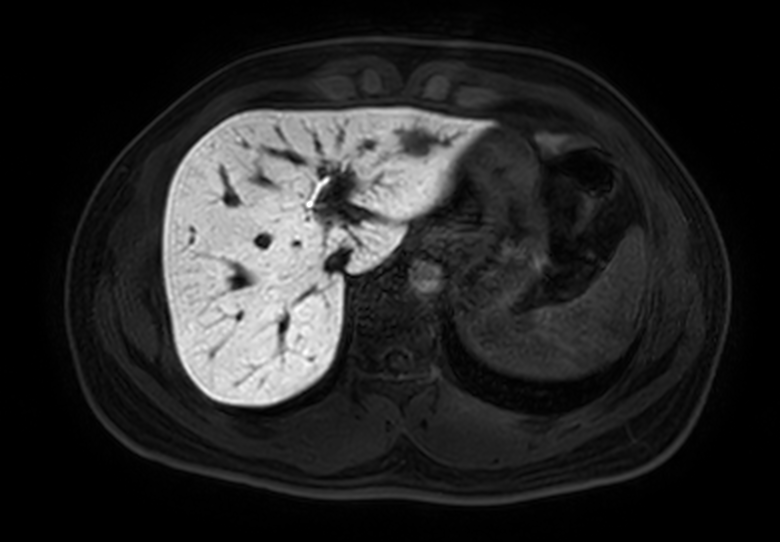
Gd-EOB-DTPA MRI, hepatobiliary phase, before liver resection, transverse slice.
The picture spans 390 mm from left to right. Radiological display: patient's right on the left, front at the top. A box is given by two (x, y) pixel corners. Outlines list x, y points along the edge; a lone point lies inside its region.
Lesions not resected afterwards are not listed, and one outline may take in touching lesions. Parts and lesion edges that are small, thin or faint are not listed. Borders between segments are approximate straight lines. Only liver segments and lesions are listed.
Segment I (caudate lobe) occupies (326, 222)-(405, 273). Segment III (left lateral section, inferior) is seen at (314, 108)-(493, 219). Segment IV (left medial section): outline (258, 110) (315, 114) (321, 169) (313, 172) (317, 174) (317, 183) (305, 198) (305, 209) (202, 137) (202, 132) (222, 120). Segment VII (right posterior section, superior) lies at (164, 260)-(343, 403). Segment VIII (right anterior section, superior): outline (200, 136) (309, 212) (325, 234) (325, 249) (331, 257) (164, 289) (160, 265) (162, 212) (172, 176). The liver lesion occupies (400, 130)-(429, 155), lying in segment III, measuring 16 mm on this slice, darker than the surrounding parenchyma.